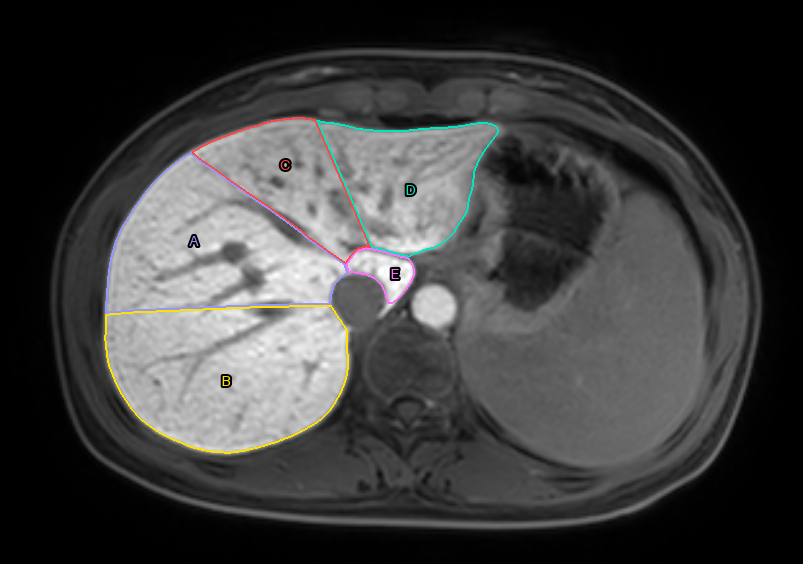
Gadoxetic acid (Gd-EOB-DTPA) enhanced liver MRI, hepatobiliary phase, axial slice, with regions outlined and lettered.
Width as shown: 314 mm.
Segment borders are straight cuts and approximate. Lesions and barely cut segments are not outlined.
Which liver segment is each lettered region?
A: S8
B: S7
C: S4
D: S2
E: S1